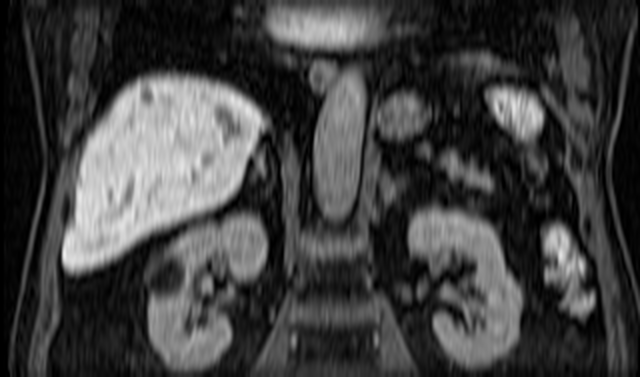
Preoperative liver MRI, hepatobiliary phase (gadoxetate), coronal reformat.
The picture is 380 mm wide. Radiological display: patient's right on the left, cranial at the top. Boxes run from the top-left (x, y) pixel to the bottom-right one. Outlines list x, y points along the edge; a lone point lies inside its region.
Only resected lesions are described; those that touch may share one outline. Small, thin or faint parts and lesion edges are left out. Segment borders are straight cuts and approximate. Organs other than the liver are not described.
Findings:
- Segment V: outline 81,153 246,153 247,169 220,211 199,211 188,223 177,223 174,229 161,229 144,241 124,241 127,251 118,259 60,258 64,237 76,216
- Segment VI: outline 60,259 116,259 117,263 107,264 104,270 83,270 80,276 71,276 68,270 62,269
- Segment VII: outline 143,77 198,77 234,88 259,107 261,128 253,151 246,131 226,122 230,113 222,105 193,99 190,93 167,93 164,87 135,87
- Segment VIII: outline 131,82 135,88 164,88 167,94 212,100 229,113 227,124 245,131 251,152 84,152 88,136 106,116 106,107 114,106 120,89 128,88
No lesion that was later resected is cut by this slice.